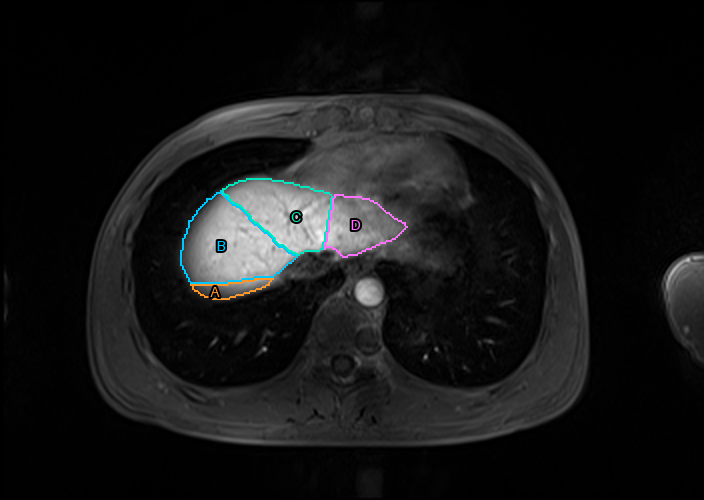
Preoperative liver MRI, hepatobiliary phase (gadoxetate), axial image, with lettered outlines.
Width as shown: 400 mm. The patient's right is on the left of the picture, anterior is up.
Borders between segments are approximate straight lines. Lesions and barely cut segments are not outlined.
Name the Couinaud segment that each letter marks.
A: segment 7
B: segment 8
C: segment 4
D: segment 2